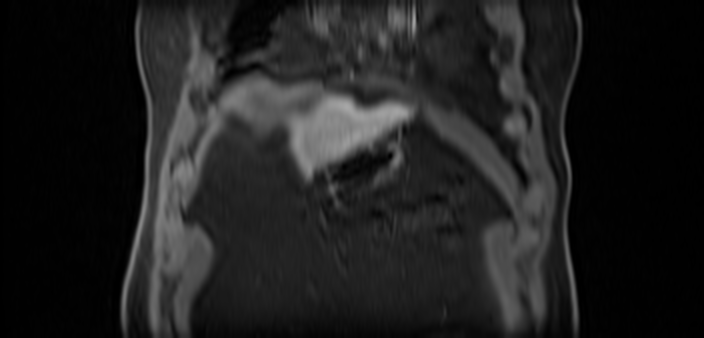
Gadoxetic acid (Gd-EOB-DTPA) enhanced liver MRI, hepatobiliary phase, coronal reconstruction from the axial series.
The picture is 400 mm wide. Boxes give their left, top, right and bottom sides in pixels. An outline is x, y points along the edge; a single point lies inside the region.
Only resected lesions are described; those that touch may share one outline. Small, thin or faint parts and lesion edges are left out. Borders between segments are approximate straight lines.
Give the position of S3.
Outline (311, 116) (406, 116) (407, 120) (402, 126) (381, 131) (372, 142) (360, 142) (357, 151) (351, 152) (349, 157) (337, 157) (334, 163) (327, 163) (316, 173) (301, 173) (298, 165) (302, 159) (296, 151) (296, 132) (308, 125).
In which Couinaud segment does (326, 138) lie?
S3.
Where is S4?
(236, 94).
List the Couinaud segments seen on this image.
S2, S3 and S4.